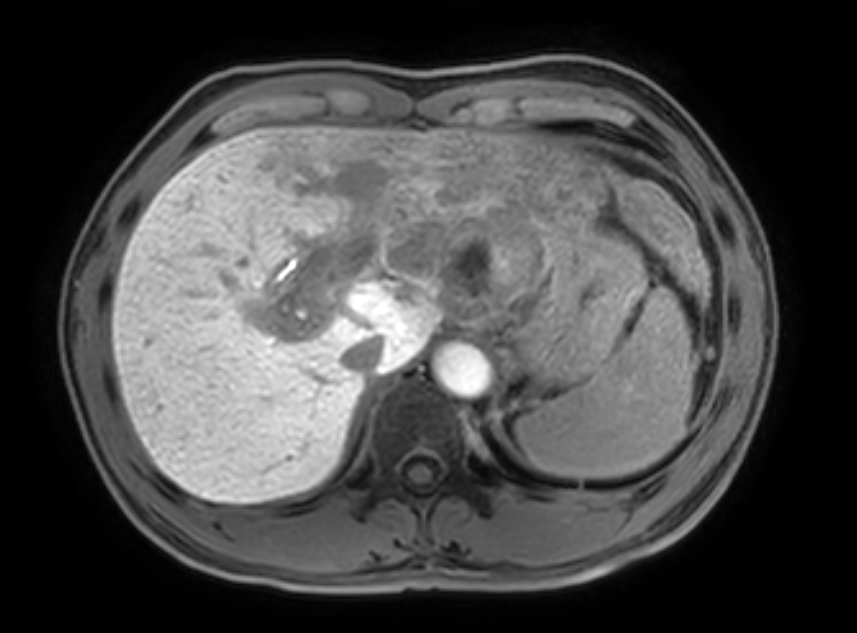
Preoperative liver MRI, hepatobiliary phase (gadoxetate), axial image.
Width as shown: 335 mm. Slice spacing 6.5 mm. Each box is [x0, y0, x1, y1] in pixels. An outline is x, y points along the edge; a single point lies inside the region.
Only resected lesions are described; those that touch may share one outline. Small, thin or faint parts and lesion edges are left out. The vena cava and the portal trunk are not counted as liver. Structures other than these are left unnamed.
The liver lies at outline 263,129 609,160 691,214 710,296 698,307 671,282 614,189 487,320 409,288 371,228 339,219 268,269 251,325 292,348 375,287 434,308 431,339 388,371 379,339 348,347 362,389 321,484 260,502 185,490 127,413 112,301 161,190 204,150. The spleen lies at outline 655,292 674,296 689,343 685,347 689,392 678,432 659,452 631,466 586,474 544,468 520,442 516,420 543,405 592,393 632,342 640,312. Focal liver lesion 1 is seen at [336, 158, 388, 196], longest diameter 21 mm here, hypointense to the surrounding liver. Focal liver lesion 2 lies at [386, 201, 543, 320] and [437, 180, 479, 208], measuring 62 mm on this slice (largest piece). Focal liver lesion 3: [557, 187, 572, 201], 6 mm across on this slice.